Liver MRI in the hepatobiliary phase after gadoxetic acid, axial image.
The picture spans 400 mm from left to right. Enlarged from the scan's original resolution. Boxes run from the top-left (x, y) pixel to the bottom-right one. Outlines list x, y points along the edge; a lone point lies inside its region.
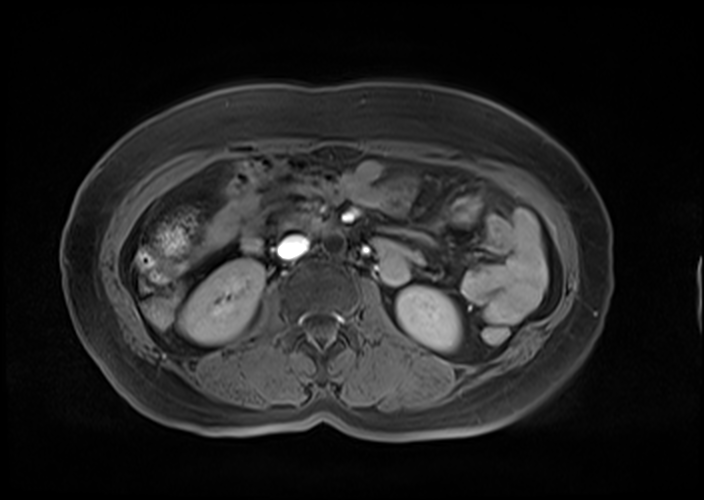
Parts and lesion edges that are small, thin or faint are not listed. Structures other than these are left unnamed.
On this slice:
- Right paraspinal musculature: outline 260,346 281,348 284,354 301,352 313,362 311,383 303,388 303,399 299,403 238,403 220,397 198,381 196,366 200,360 214,354 245,354
- Left paraspinal musculature: outline 384,344 447,364 455,374 453,387 431,403 402,405 395,409 386,409 379,403 348,403 342,388 328,375 330,364 344,350 351,350 361,358 366,348 379,348